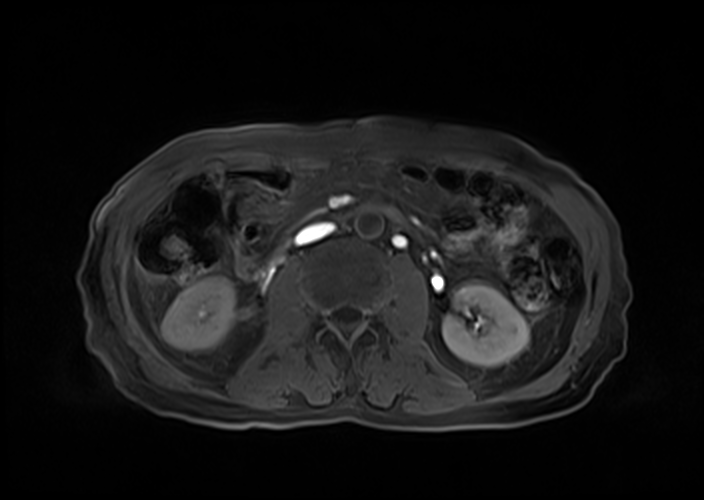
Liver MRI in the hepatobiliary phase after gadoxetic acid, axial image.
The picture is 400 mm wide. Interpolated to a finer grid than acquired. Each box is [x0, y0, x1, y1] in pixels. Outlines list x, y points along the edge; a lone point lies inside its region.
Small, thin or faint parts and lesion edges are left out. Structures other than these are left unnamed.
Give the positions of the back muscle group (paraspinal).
The right back muscle group (paraspinal) is seen at outline 318,352 331,354 345,374 345,387 335,392 333,401 314,403 301,385 289,388 289,403 254,403 232,393 232,384 236,380 249,378 288,358 305,354 312,364 317,364. The left back muscle group (paraspinal) lies at outline 382,350 388,358 399,350 408,360 425,364 430,372 465,384 477,394 475,401 463,409 420,411 410,407 412,396 402,391 391,403 374,403 368,397 366,366 368,358.